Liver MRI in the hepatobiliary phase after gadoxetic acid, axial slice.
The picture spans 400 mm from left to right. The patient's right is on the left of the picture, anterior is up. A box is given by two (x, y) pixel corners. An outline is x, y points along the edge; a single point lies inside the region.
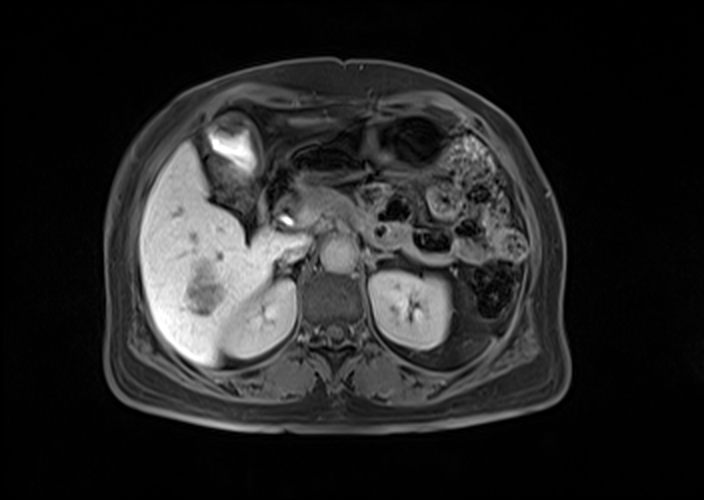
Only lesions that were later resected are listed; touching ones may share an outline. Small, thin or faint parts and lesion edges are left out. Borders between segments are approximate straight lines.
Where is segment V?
Outline (184, 140) (197, 152) (209, 188) (207, 199) (216, 208) (235, 216) (243, 230) (245, 245) (251, 246) (252, 238) (262, 230) (277, 232) (283, 236) (281, 257) (140, 259) (138, 234) (146, 198) (170, 154).
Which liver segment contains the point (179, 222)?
Segment V.
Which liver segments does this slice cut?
Segments I, V and VI.